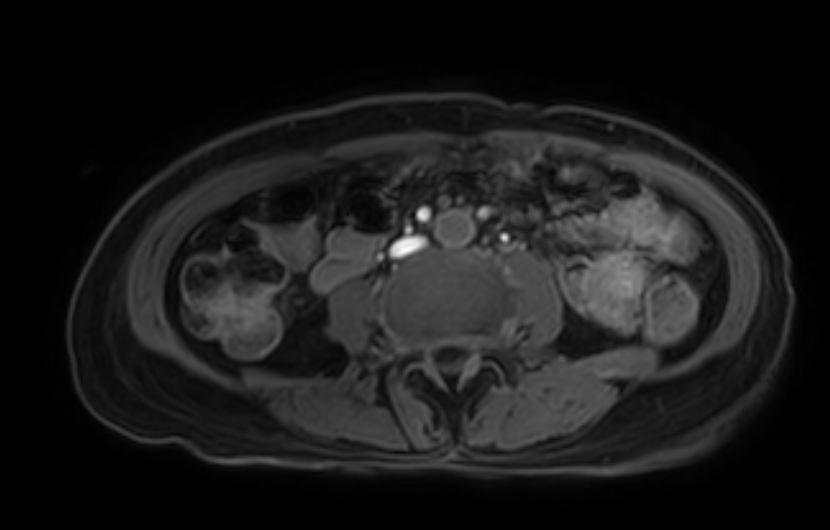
Preoperative liver MRI, hepatobiliary phase (gadoxetate), transverse slice.
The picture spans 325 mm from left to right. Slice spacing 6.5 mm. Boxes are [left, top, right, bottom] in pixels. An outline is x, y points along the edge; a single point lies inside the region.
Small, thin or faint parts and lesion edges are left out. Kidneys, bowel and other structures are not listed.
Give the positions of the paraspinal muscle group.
Paraspinal muscle group: outline 351,368 355,381 367,375 376,379 375,407 386,410 408,449 376,446 341,436 330,438 273,413 271,403 334,386 and outline 395,384 400,385 410,399 419,401 432,413 430,418 423,417 424,428 420,433 422,440 417,449 405,431 398,411 390,401 391,388 and outline 530,374 584,375 615,388 617,394 589,421 568,432 518,448 500,448 494,440 471,445 471,425 482,399 502,388 516,394 524,375.